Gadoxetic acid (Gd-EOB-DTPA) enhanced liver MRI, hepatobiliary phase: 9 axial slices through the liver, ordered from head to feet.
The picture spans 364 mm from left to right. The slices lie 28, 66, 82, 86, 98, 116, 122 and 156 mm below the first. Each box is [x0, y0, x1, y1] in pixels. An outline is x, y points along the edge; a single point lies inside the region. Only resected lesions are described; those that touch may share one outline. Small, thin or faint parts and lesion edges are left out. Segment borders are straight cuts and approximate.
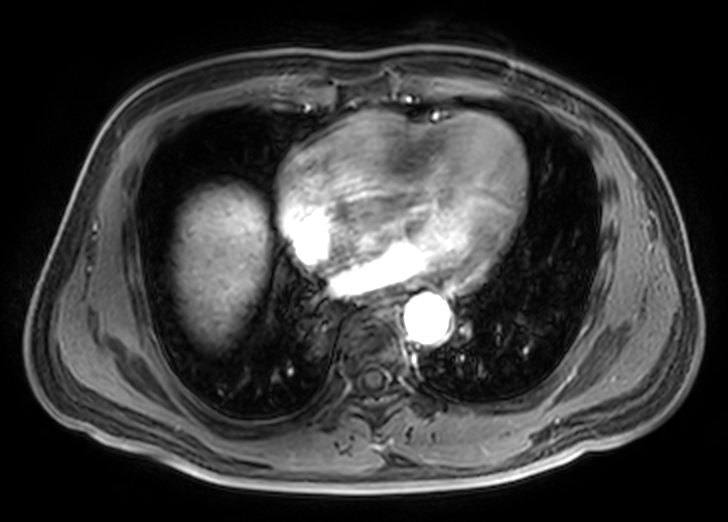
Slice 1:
Seen here: segments VII and VIII.
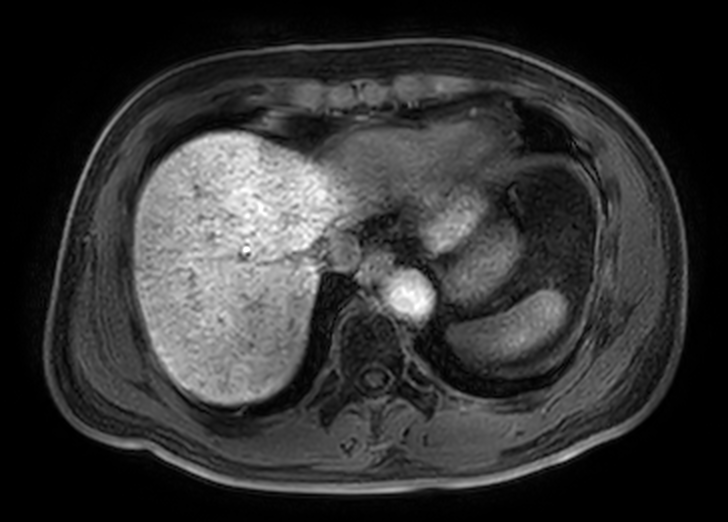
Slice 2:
Seen here: segments II, IV, VII and VIII.
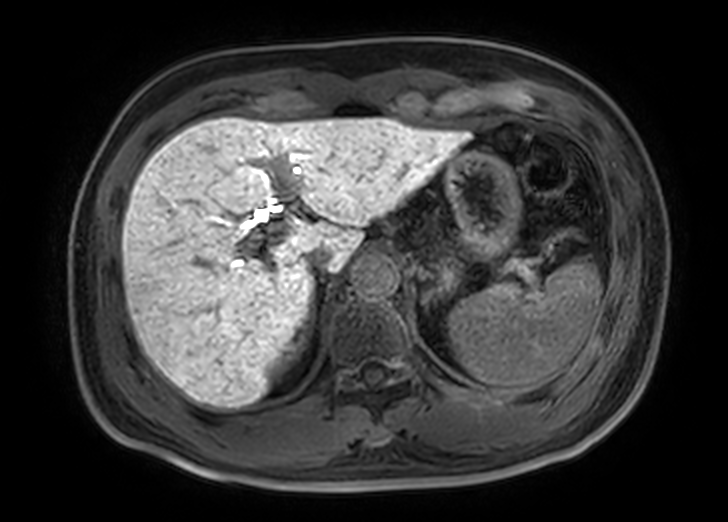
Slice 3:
Seen here: segments I, III, IV, V and VI.
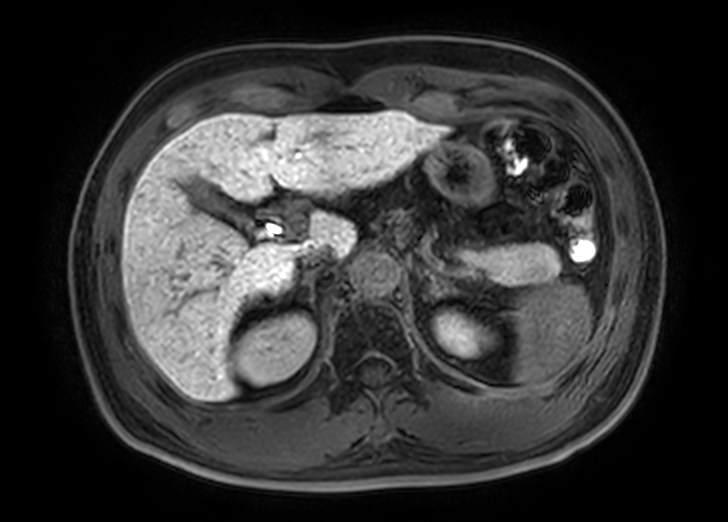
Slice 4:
Seen here: segments I, III, IV, V and VI. Lesion 1 at [314, 126, 335, 155], lying in segment III, longest diameter 16 mm here. Lesion 2 at [328, 176, 337, 185], located in segment III, longest diameter 5 mm here, hypointense to the surrounding liver.
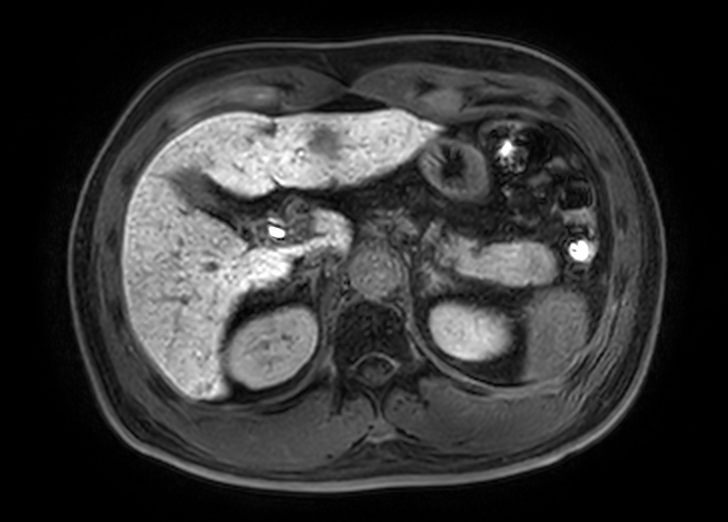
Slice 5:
Seen here: segments I, III, IV, V and VI. Lesion 1 at [308, 126, 343, 159], in segment III, longest diameter 20 mm here, hypointense relative to the liver. Lesion 2 at [328, 176, 337, 185], lying in segment III, longest diameter 6 mm here, hypointense relative to the liver.
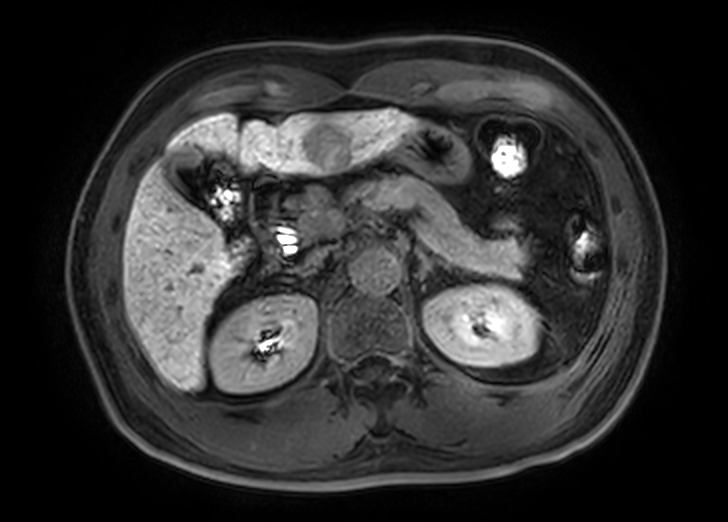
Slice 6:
Seen here: segments III, IV, V and VI. Lesion 1 at [302, 124, 353, 173], lying in segment III, longest diameter 28 mm here, hypointense relative to the liver.
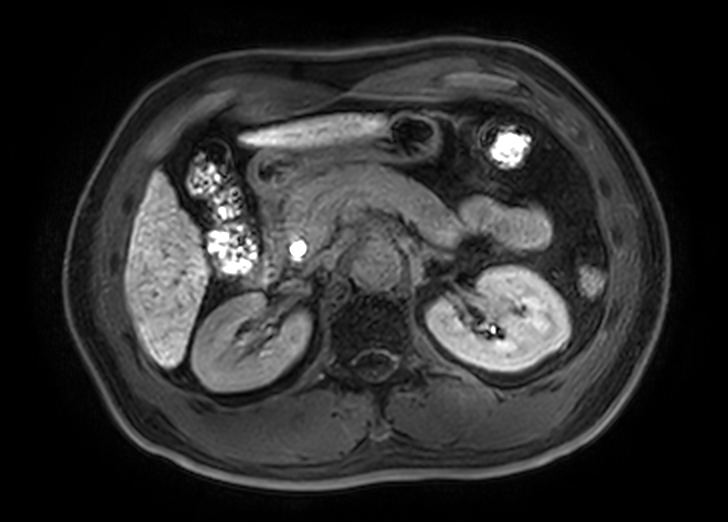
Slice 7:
Seen here: segments III, V and VI.
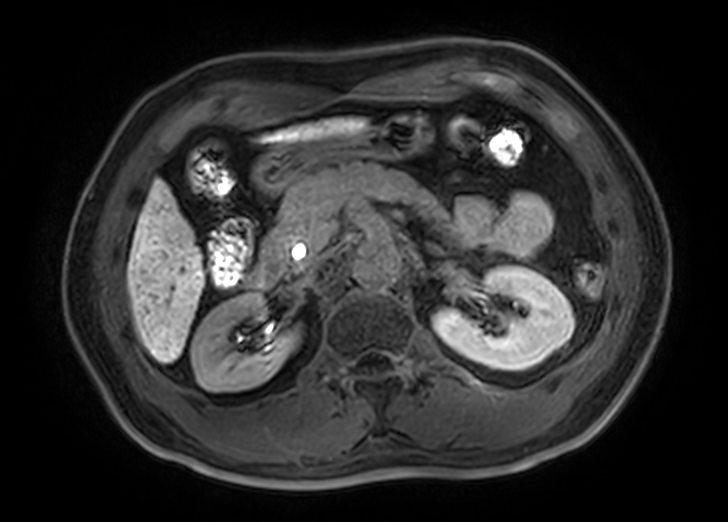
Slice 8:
Seen here: segments III, V and VI.
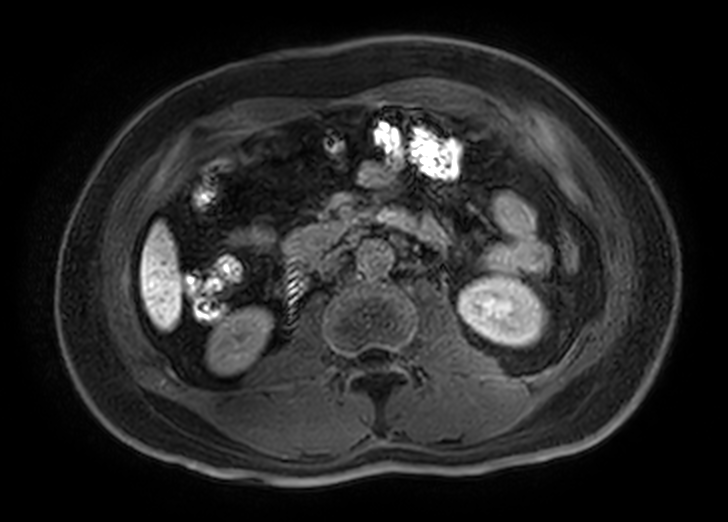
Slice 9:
Seen here: the liver.
Overall: lesion 1 in segment III, up to 28 mm across; lesion 2 in segment III, up to 6 mm across; later resected.